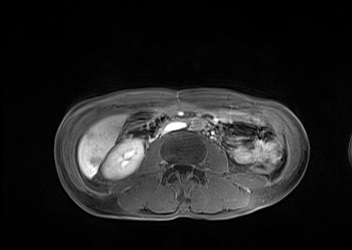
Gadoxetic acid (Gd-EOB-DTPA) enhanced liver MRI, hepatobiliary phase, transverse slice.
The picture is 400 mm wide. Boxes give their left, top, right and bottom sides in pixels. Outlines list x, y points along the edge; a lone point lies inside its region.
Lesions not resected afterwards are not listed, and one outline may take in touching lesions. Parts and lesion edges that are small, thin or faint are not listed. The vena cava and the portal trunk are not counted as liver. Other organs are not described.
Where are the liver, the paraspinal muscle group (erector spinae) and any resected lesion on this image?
The liver is seen at outline (125, 113) (128, 114) (119, 130) (118, 135) (116, 136) (114, 144) (100, 162) (97, 171) (91, 177) (87, 176) (79, 164) (78, 144) (80, 139) (83, 137) (86, 131) (89, 130) (98, 121) (109, 116). Right paraspinal muscle group (erector spinae): left=119, top=177, right=179, bottom=210. Left paraspinal muscle group (erector spinae): left=191, top=177, right=249, bottom=210.